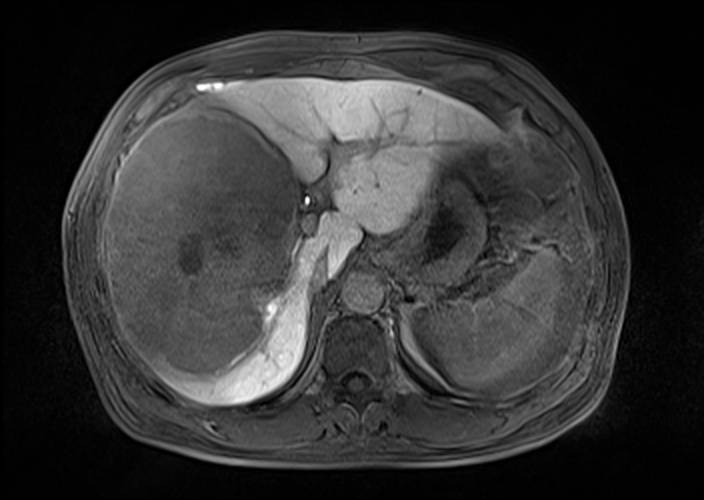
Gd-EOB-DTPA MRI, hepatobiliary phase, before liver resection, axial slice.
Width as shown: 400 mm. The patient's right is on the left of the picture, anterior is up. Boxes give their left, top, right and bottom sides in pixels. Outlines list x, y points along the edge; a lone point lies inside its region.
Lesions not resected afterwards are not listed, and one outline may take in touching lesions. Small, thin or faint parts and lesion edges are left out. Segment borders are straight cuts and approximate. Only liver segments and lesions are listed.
Segment I (caudate lobe) is seen at (339, 232). Segment III (left lateral section, inferior): (399, 130). Segment IV (left medial section) is seen at (298, 113). Segment V (right anterior section, inferior) lies at (204, 223). Segment VI (right posterior section, inferior) lies at (252, 355). The liver lesion lies at left=108, top=104, right=299, bottom=373, in segment V, longest diameter 154 mm here, hypointense relative to the liver.